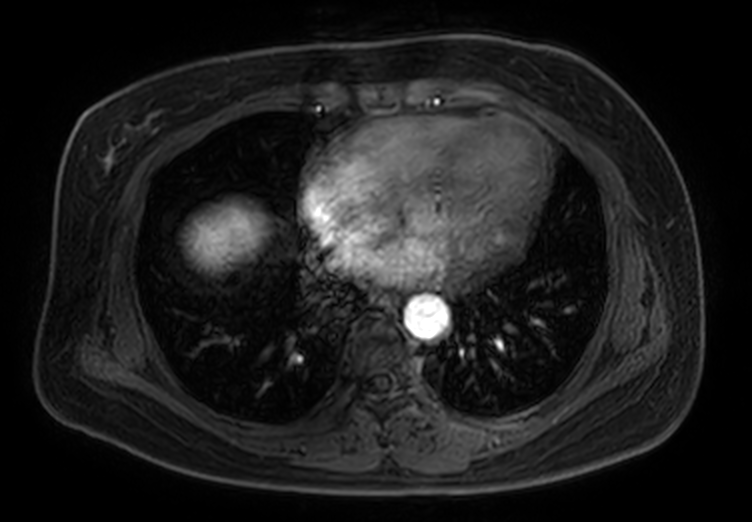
Liver MRI in the hepatobiliary phase after gadoxetic acid, axial slice.
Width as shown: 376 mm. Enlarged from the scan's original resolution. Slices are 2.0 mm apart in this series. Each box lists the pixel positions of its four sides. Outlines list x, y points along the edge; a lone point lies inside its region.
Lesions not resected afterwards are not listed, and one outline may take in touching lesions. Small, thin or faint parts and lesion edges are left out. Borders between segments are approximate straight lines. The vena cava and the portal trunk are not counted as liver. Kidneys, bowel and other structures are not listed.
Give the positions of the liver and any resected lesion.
The liver is seen at outline (226, 204) (241, 204) (253, 210) (261, 220) (261, 235) (245, 255) (221, 267) (206, 267) (192, 257) (186, 236) (196, 218).
This slice passes through no resected lesion.